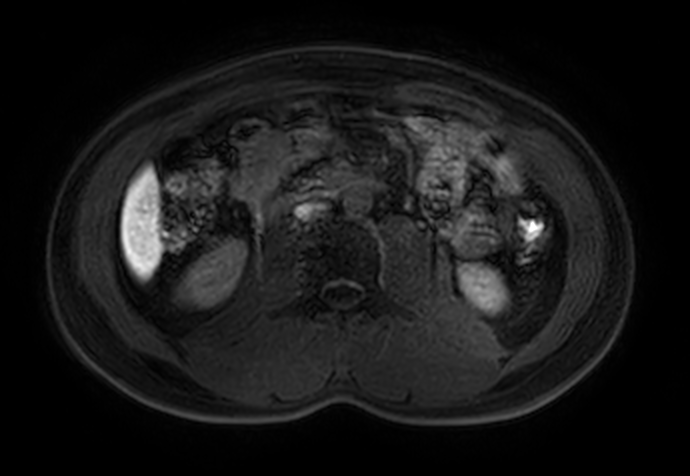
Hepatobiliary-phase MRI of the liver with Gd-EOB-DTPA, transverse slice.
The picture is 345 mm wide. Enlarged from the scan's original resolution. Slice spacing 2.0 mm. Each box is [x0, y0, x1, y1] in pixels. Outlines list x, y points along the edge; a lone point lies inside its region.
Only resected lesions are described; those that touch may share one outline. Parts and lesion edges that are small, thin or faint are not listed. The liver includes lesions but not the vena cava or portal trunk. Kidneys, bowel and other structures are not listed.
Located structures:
- Liver: [122, 170, 161, 275]
- Right paraspinal muscle group (erector spinae): [188, 318, 331, 399]
- Left paraspinal muscle group (erector spinae): [352, 318, 499, 399]
No lesion that was later resected is cut by this slice.